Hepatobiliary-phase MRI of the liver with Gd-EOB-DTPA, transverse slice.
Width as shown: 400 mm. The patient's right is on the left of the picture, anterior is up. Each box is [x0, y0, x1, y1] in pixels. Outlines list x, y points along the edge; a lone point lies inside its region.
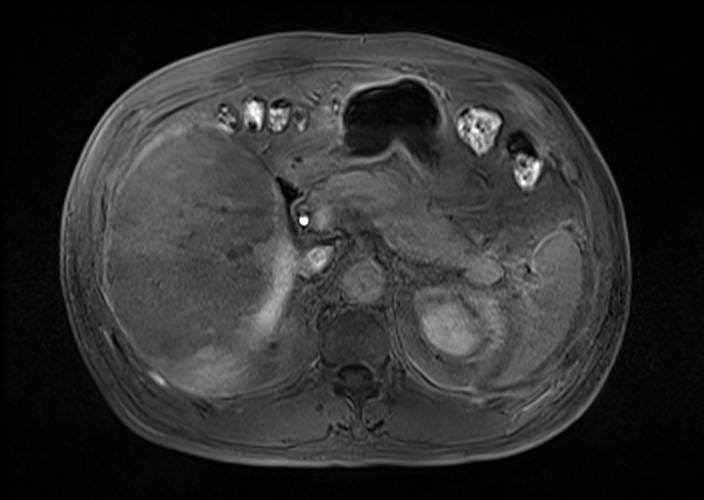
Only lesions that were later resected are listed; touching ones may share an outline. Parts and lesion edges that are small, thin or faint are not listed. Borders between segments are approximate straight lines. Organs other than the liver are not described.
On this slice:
- S5: (196, 237)
- S6: (223, 359)
- Lesion: [108, 132, 283, 367]; lying in S5; 135 mm across on this slice; darker than the surrounding parenchyma